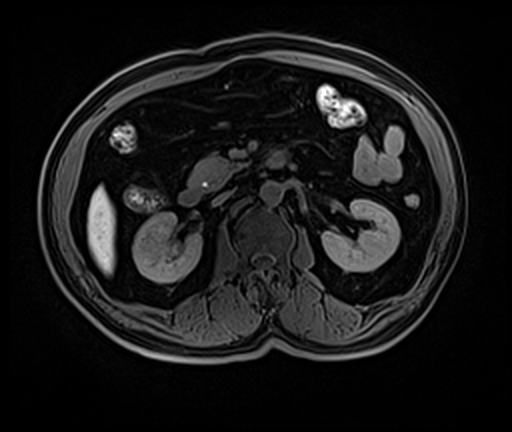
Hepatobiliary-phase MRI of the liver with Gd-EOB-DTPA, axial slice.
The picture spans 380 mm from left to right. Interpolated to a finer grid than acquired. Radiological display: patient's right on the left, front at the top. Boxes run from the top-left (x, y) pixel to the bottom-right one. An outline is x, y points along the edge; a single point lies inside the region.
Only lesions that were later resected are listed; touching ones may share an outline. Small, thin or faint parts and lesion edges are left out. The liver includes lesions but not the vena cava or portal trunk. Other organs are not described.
On this slice:
- Liver: outline 98,186 103,188 103,191 107,194 107,199 115,206 115,215 113,216 115,257 111,264 111,277 100,267 94,252 88,245 88,206
- Right paraspinal musculature: outline 226,286 233,286 244,298 248,288 257,288 257,303 252,301 249,307 261,321 251,333 232,335 223,343 198,343 174,331 176,312 196,302 203,302 205,319 211,324 210,298
- Left paraspinal musculature: outline 278,282 285,282 290,294 309,288 317,296 322,310 328,307 329,298 359,312 361,321 357,331 335,341 316,341 290,329 282,321 284,310 272,293